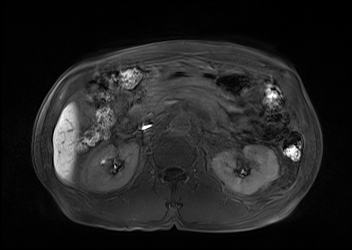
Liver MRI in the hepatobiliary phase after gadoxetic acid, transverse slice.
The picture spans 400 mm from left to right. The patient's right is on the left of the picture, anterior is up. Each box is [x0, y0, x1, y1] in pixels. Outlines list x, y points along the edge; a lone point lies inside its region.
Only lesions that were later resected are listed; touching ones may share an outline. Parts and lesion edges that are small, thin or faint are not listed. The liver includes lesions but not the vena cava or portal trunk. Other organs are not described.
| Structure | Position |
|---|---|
| liver | [54, 101, 77, 180] |
| right paraspinal muscle group (erector spinae) | (143, 203) |
| left paraspinal muscle group (erector spinae) | [177, 185, 247, 222] |
This slice passes through no resected lesion.